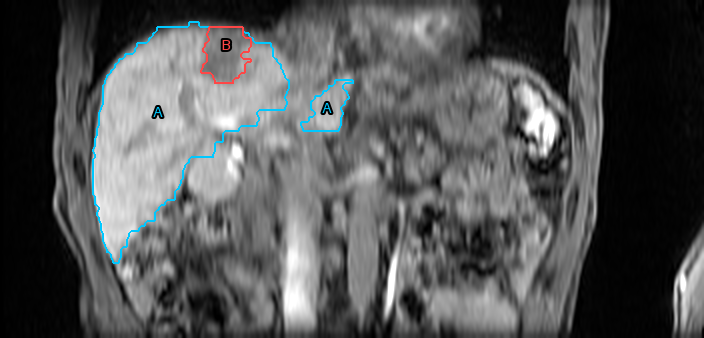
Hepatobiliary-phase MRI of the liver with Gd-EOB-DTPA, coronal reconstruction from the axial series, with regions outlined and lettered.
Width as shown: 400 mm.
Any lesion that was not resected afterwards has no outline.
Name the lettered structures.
A: liver
B: focal liver lesion (later resected)